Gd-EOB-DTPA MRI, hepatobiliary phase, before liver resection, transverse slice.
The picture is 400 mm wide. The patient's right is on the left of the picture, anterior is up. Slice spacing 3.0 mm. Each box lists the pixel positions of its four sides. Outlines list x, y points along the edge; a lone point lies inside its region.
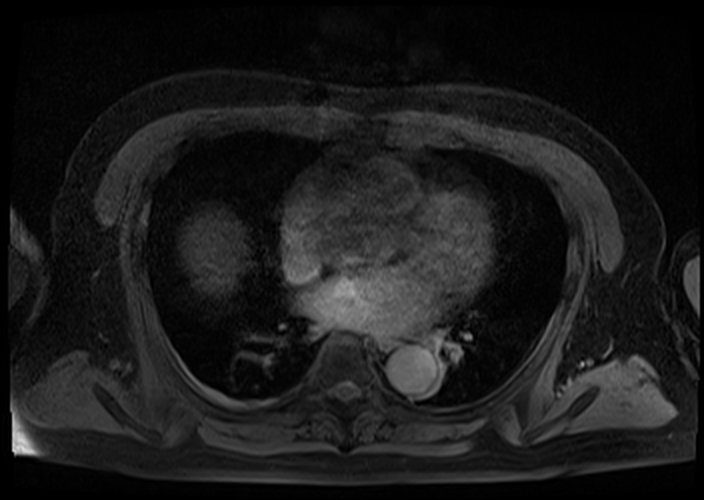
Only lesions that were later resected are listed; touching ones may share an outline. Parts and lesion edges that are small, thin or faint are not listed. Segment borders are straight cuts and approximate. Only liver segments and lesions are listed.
Segment 8 occupies outline (206, 210) (225, 214) (237, 234) (235, 271) (227, 281) (217, 285) (200, 281) (190, 271) (184, 255) (186, 226) (196, 214).